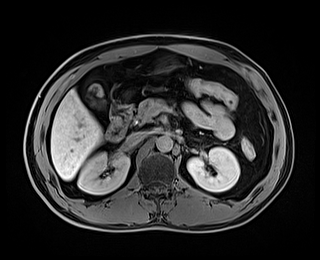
Hepatobiliary-phase MRI of the liver with Gd-EOB-DTPA, transverse slice.
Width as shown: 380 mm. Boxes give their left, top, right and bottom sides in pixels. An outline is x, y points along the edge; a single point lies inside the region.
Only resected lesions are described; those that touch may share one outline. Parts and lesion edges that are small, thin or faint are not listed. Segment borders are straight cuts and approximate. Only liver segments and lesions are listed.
Segment V: (74, 130). Segment VI lies at (67, 165).
This slice passes through no resected lesion.